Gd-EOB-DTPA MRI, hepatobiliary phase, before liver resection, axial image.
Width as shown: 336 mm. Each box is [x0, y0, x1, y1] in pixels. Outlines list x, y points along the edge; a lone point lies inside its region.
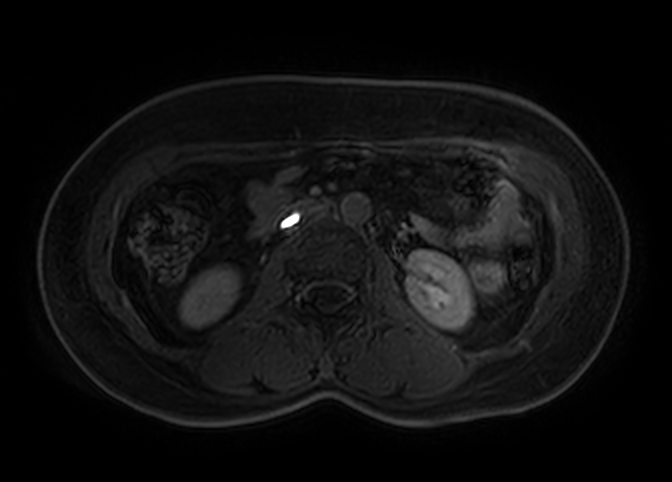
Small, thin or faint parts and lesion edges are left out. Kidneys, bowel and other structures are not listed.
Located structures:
- Right back muscle group (paraspinal): [202, 326, 321, 389]
- Left back muscle group (paraspinal): [336, 330, 463, 397]